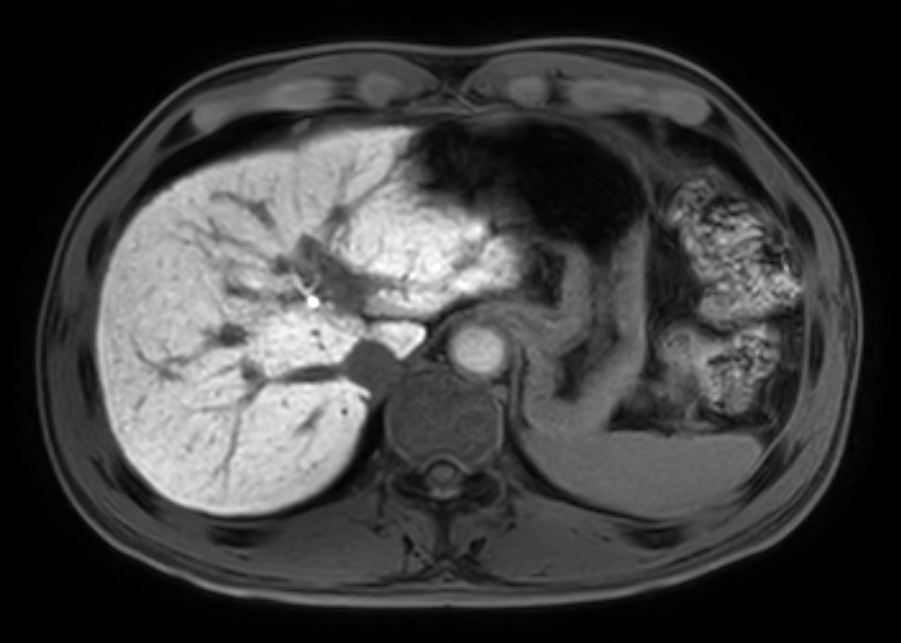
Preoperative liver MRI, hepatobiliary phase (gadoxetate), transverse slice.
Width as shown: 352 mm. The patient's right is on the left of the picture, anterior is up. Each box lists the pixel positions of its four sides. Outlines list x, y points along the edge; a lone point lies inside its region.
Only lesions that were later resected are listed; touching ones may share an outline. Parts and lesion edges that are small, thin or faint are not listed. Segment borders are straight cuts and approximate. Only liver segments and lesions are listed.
On this slice:
- Segment I (caudate lobe): (401, 335)
- Segment II (left lateral section, superior): (419, 257)
- Segment IV (left medial section): (241, 222)
- Segment VII (right posterior section, superior): (250, 449)
- Segment VIII (right anterior section, superior): (163, 331)
This slice passes through no resected lesion.